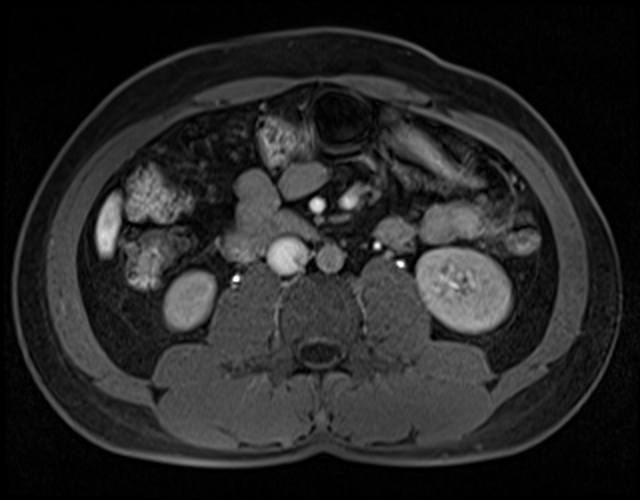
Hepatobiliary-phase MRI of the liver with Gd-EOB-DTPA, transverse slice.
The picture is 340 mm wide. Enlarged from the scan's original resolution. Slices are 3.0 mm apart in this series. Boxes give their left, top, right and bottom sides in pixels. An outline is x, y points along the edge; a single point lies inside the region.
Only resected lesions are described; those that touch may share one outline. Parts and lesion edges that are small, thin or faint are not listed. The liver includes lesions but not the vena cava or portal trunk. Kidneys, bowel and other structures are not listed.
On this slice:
- Liver: outline (112, 196) (117, 198) (119, 219) (117, 220) (117, 227) (115, 228) (113, 239) (111, 240) (111, 249) (107, 253) (104, 253) (103, 251) (100, 251) (100, 246) (98, 245) (98, 220) (100, 219) (100, 212) (102, 211) (104, 204)
- Right paraspinal muscle group: outline (256, 376) (265, 376) (270, 390) (281, 390) (298, 380) (309, 382) (315, 405) (303, 416) (303, 433) (269, 443) (233, 437) (208, 441) (180, 435) (162, 419) (162, 400) (168, 394)
- Left paraspinal muscle group: outline (410, 372) (426, 378) (449, 374) (481, 390) (487, 398) (485, 417) (471, 429) (429, 445) (418, 443) (413, 427) (399, 439) (389, 441) (354, 441) (334, 429) (334, 416) (328, 411) (326, 397) (330, 380) (345, 378) (359, 386)
This slice passes through no resected lesion.